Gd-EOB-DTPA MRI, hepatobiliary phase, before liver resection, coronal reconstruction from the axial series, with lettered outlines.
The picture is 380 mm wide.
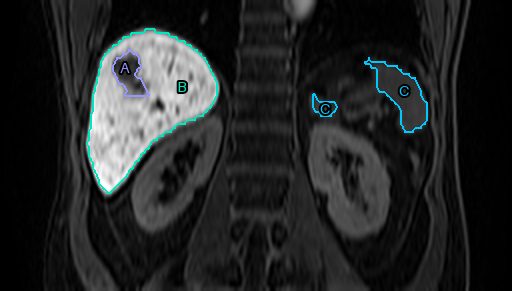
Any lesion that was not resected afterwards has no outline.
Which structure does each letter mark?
A: focal liver lesion (later resected)
B: liver
C: spleen